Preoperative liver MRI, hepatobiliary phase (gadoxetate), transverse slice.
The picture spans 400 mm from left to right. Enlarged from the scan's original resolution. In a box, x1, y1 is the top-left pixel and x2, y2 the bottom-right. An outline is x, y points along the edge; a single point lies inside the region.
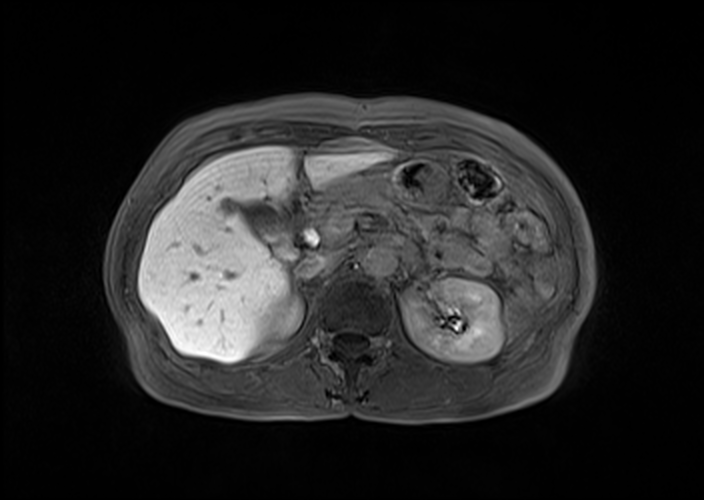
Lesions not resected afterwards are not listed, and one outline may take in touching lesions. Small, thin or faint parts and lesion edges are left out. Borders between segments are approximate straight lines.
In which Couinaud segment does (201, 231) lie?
Segment V (right anterior section, inferior).
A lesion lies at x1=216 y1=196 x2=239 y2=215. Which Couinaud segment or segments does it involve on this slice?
Segment V.
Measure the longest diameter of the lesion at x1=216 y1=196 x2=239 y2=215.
About 14 mm.
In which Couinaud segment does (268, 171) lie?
Segment IV (left medial section).
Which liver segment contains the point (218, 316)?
Segment VI (right posterior section, inferior).
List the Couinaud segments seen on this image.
Segments III, IV, V and VI.
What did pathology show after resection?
Hepatic metastasis.